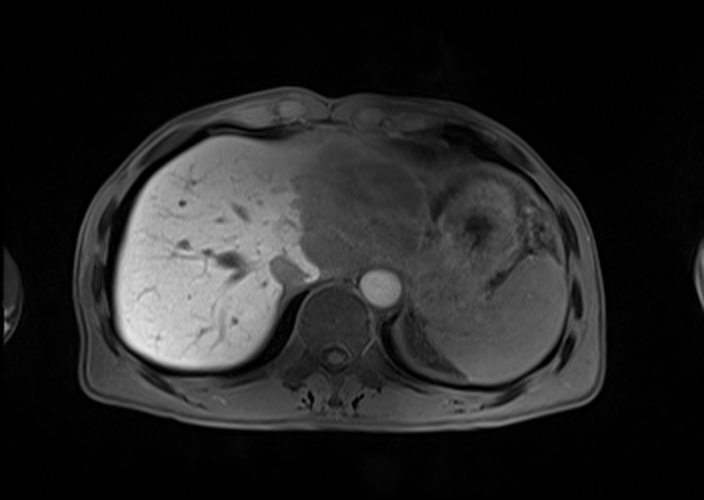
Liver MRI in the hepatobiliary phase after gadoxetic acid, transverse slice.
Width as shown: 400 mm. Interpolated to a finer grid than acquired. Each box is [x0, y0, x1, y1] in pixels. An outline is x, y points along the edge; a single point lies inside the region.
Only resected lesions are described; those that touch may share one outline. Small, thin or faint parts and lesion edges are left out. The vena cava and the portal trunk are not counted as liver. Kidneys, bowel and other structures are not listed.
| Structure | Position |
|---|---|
| liver | [114, 136, 427, 371] |
| spleen | [426, 256, 563, 381] |
| focal liver lesion | [290, 142, 423, 275]; 81 mm across on this slice; hypointense relative to the liver |